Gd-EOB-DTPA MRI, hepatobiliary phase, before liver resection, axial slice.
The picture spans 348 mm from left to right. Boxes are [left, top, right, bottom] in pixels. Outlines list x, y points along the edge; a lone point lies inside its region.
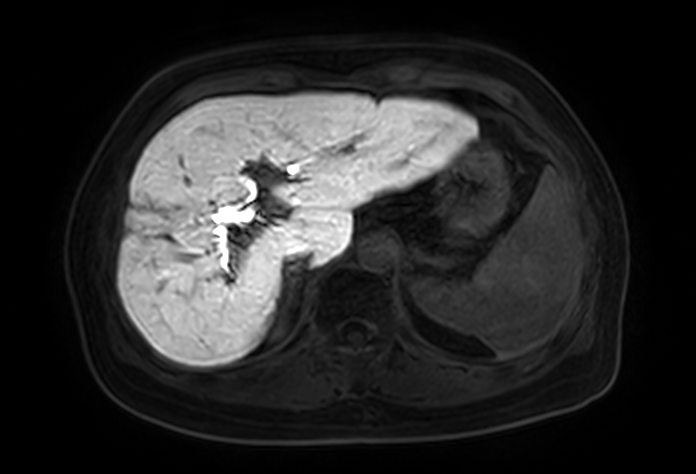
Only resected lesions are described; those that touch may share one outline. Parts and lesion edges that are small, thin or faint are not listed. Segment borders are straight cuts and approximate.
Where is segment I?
Outline 298,206 345,208 351,212 349,243 319,267 308,265 312,257 309,253 284,253 274,235 274,228.
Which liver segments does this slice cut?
Segments I, III, IV, V and VI.
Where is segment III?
Outline 290,96 357,96 374,104 384,100 435,102 471,118 475,133 427,175 401,187 380,189 351,209 294,207 272,193 276,182 306,181 278,167 270,98.
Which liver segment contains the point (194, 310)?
Segment VI.